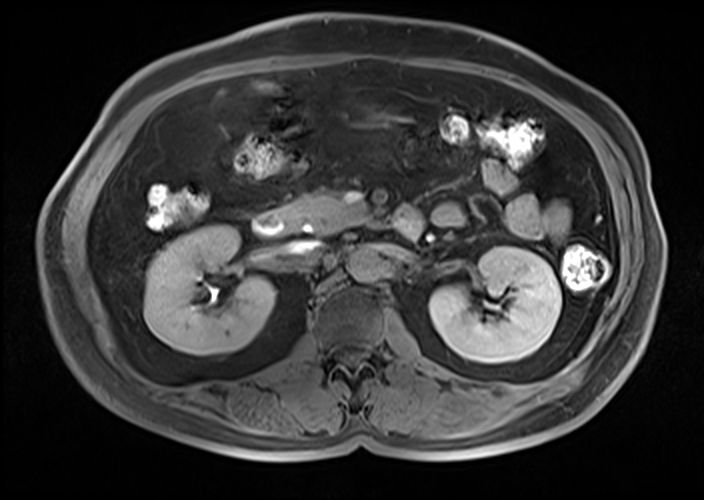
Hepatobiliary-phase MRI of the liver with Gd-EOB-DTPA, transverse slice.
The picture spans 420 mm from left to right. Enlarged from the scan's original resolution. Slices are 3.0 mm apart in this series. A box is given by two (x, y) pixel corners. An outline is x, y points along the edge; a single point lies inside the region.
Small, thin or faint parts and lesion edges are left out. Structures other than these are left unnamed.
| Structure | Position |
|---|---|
| right paraspinal muscle group | outline (316, 370) (321, 374) (322, 390) (328, 382) (349, 388) (347, 405) (339, 408) (341, 421) (333, 433) (268, 435) (238, 425) (226, 413) (226, 398) (236, 390) (269, 392) (294, 376) |
| left paraspinal muscle group | outline (390, 368) (407, 370) (414, 376) (433, 380) (444, 390) (487, 390) (499, 398) (497, 413) (485, 425) (443, 437) (382, 431) (372, 423) (372, 410) (362, 395) (362, 388) (368, 380) (379, 380) (385, 384) (386, 372) |